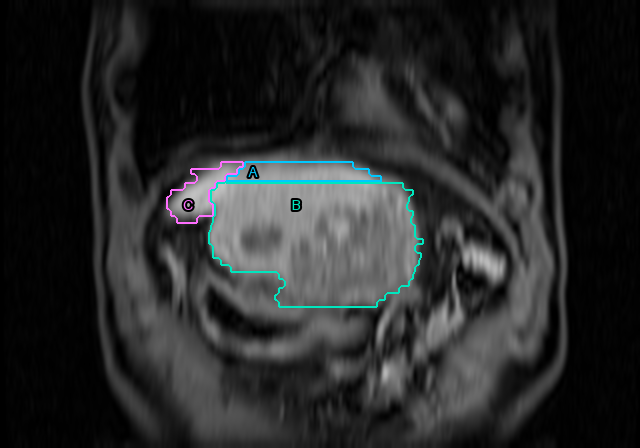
Hepatobiliary-phase MRI of the liver with Gd-EOB-DTPA, coronal reformat, with lettered outlines.
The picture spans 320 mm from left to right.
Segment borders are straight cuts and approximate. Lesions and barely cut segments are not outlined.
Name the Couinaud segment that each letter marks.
A: segment II (left lateral section, superior)
B: segment III (left lateral section, inferior)
C: segment IV (left medial section)